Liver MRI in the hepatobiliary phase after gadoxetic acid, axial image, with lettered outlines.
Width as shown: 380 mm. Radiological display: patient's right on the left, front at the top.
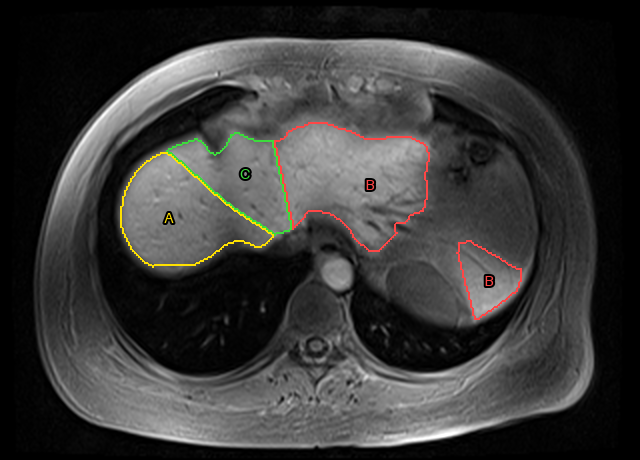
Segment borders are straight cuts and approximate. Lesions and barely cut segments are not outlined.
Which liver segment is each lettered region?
A: segment 8
B: segment 2
C: segment 4